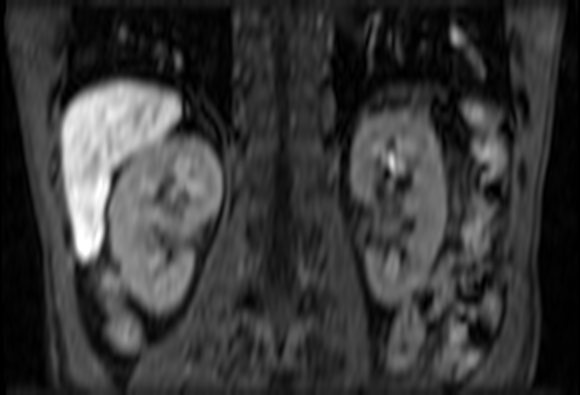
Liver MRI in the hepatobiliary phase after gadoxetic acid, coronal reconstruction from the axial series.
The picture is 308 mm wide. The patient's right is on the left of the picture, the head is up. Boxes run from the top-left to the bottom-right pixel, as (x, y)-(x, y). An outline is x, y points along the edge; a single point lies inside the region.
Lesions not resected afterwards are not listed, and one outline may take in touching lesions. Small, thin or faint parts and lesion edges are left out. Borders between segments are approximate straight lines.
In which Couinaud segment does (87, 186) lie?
Segment VI.
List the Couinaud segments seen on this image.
Segments VI and VII.